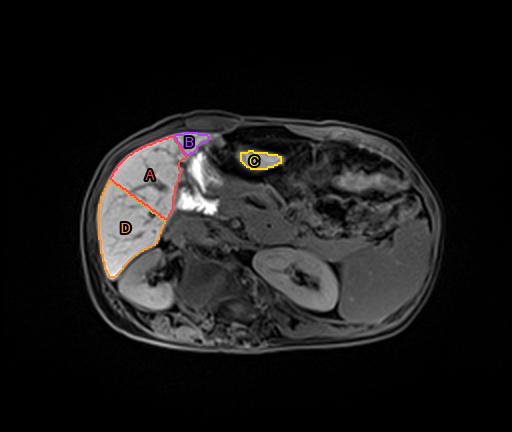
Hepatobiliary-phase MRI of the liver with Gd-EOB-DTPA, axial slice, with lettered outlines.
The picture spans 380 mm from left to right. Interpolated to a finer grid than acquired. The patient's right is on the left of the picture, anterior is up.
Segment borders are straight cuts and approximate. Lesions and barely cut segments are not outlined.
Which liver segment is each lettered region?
A: Couinaud segment V
B: Couinaud segment IV
C: Couinaud segment III
D: Couinaud segment VI